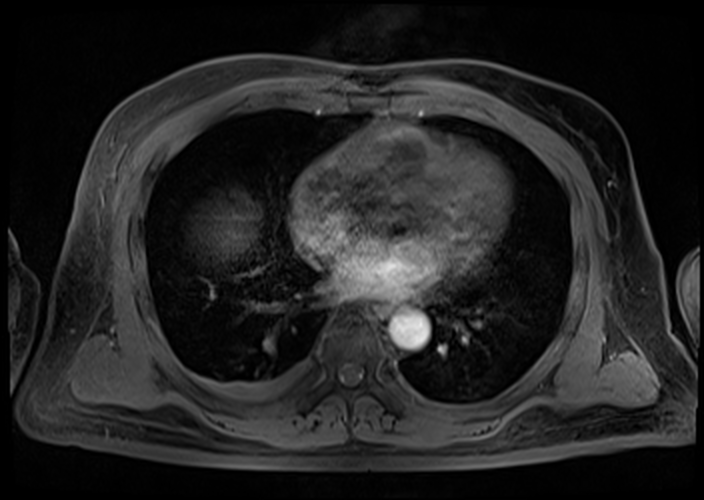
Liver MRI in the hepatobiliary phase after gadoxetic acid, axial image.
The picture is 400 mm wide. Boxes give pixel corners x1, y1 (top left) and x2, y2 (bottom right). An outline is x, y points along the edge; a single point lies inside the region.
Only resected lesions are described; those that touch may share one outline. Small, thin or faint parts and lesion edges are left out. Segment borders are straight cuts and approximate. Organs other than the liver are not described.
Located structures:
- Segment 7: x1=190 y1=190 x2=261 y2=257
This slice passes through no resected lesion.